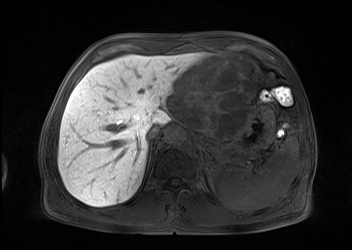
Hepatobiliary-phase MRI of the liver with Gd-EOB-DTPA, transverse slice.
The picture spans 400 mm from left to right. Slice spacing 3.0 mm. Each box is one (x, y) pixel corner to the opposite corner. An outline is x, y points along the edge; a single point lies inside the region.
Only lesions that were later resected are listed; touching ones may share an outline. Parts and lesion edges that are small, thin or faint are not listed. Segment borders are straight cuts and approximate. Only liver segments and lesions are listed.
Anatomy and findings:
- S1: (159, 117)
- S2: (212, 92)
- S4: (126, 80)
- S7: (102, 176)
- S8: (90, 119)
- Liver lesion: (162, 52) to (254, 139); located in S2; 109 mm across on this slice; darker than the surrounding parenchyma